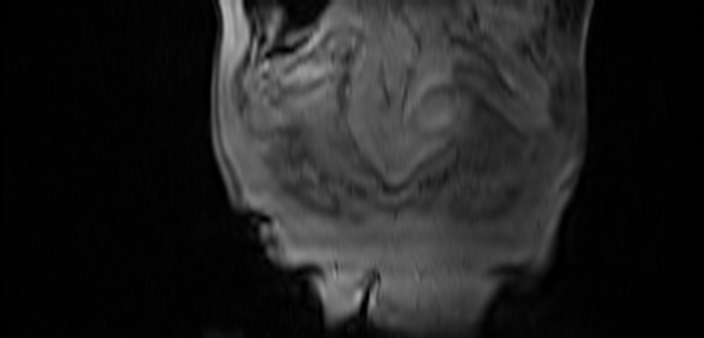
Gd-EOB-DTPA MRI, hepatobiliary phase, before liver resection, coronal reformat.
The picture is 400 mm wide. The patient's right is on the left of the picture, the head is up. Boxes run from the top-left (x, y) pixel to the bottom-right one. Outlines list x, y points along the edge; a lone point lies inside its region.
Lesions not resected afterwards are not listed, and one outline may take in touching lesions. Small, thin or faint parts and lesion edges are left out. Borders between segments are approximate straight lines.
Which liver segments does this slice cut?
Couinaud segments II and III.